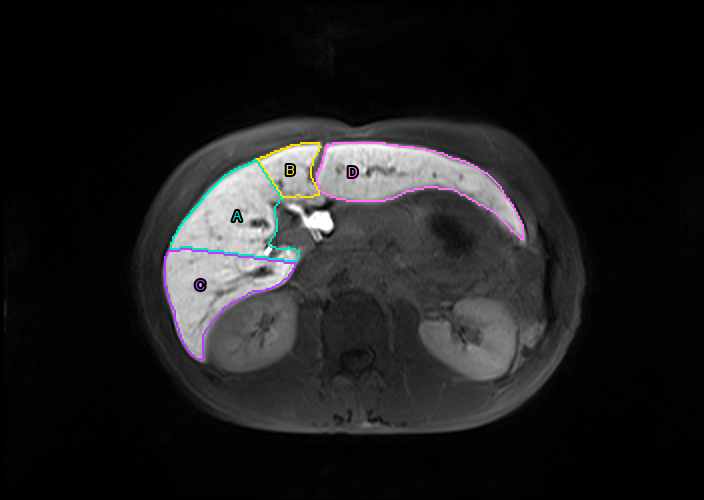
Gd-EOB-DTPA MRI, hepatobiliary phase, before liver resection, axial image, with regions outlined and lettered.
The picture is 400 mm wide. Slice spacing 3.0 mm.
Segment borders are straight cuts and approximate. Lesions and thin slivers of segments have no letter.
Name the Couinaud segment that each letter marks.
A: segment V
B: segment IV
C: segment VI
D: segment III